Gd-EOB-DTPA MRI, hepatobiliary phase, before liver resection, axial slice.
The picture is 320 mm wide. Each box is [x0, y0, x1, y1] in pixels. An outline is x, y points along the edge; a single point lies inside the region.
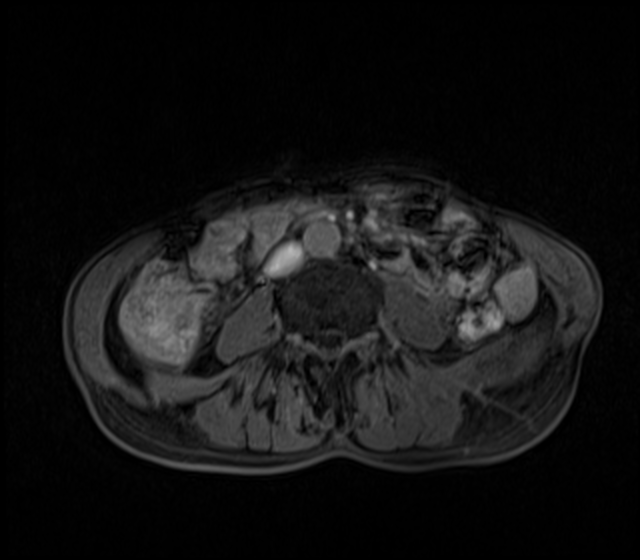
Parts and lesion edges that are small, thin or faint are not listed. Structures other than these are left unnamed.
Findings:
- Right paraspinal musculature: outline 282,374 289,376 294,390 307,390 311,413 327,426 325,437 315,445 230,447 214,443 192,425 196,408 224,390 231,390 232,402 265,408 271,422
- Left paraspinal musculature: outline 370,372 383,374 383,393 390,410 398,402 414,398 453,404 461,412 453,437 433,445 412,441 409,445 378,447 364,443 354,429 358,411 354,390 356,382